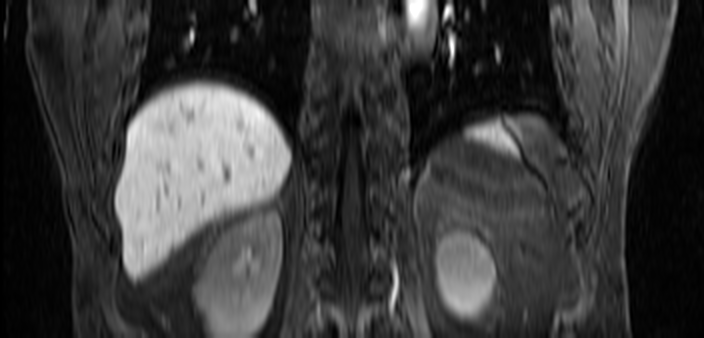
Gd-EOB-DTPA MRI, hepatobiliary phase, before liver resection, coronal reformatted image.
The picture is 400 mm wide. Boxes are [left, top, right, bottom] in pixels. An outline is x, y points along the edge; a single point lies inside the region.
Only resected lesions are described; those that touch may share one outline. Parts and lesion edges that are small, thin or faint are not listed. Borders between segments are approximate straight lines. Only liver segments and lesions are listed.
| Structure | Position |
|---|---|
| segment II | (486, 136) |
| segment VI | (159, 209) |
| segment VII | (198, 126) |
No resected lesion lies on this slice.